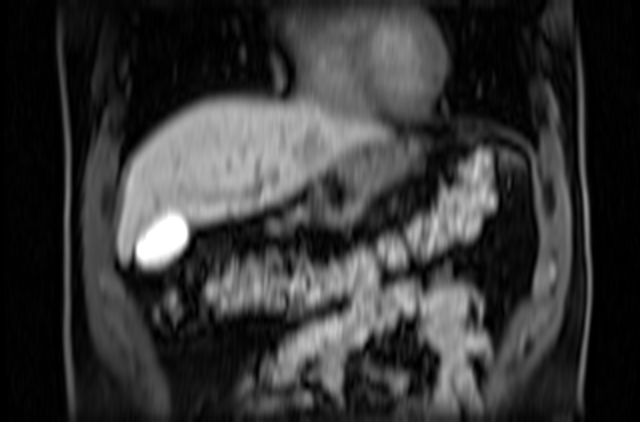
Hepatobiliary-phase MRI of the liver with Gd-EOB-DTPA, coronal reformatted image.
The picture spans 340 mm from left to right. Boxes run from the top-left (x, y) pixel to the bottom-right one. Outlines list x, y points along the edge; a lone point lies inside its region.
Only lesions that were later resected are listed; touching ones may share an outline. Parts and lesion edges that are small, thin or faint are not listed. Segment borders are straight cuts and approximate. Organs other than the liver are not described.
Segment II (left lateral section, superior) occupies outline 290,106 320,106 323,112 344,112 347,119 372,119 375,125 385,126 387,136 375,137 372,144 355,144 334,164 327,164 322,177 320,170 268,170 284,136. Segment III (left lateral section, inferior) is seen at outline 267,171 320,171 321,183 307,184 304,178 303,183 296,190 289,190 286,197 271,197 268,203 260,203 262,179. Segment IV (left medial section) occupies outline 205,99 264,99 267,106 289,106 273,163 261,179 259,203 210,223 195,223 176,203 167,203 142,223 134,202 136,153 179,112 202,106. Segment V (right anterior section, inferior) lies at outline 126,191 133,191 133,202 141,223 135,232 129,255 121,256 118,248 118,232 124,215. Focal liver lesion: (288, 138) to (329, 184), in segment II with extension into segment III, 26 mm across on this slice.